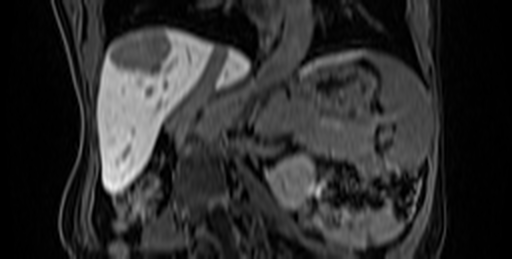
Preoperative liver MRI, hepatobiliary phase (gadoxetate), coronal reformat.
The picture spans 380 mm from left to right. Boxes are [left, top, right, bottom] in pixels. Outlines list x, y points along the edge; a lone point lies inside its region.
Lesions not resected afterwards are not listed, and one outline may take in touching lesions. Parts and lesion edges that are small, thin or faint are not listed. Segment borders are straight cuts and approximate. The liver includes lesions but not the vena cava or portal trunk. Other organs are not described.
Liver: outline 145,24 162,24 164,28 188,32 198,40 206,40 211,45 211,51 195,83 165,114 155,134 149,156 139,172 123,189 110,193 102,180 102,154 98,136 98,94 102,69 114,37 129,32 131,28 143,28 and outline 230,49 235,49 237,53 243,53 245,59 249,61 249,67 245,75 240,80 237,80 234,84 225,84 222,88 219,88 216,82 222,71 222,65 and point (337, 58). The spleen is seen at outline 378,53 391,53 405,61 423,86 423,99 431,114 431,124 427,126 429,140 422,165 395,165 398,159 388,152 398,122 392,112 382,108 382,74 371,60 366,59 376,57. The focal liver lesion lies at outline 145,24 163,25 163,31 167,33 171,45 165,63 159,65 159,71 154,76 119,72 116,65 110,63 110,49 114,47 114,37 129,32 131,28 143,28, lying in Couinaud segment VII, measuring 48 mm on this slice, hypointense relative to the liver.